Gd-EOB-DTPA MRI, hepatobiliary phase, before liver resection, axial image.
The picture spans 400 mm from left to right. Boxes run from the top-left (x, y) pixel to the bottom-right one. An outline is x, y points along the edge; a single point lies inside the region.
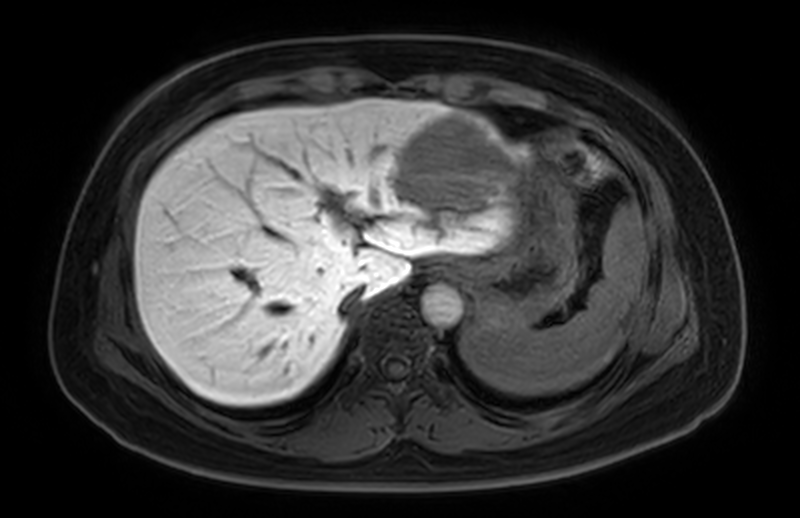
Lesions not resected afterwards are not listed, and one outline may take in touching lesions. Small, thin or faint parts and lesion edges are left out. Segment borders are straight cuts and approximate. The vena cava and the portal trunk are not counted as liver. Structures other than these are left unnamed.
Located structures:
- Liver: outline 362,98 435,102 481,118 506,146 521,144 525,165 509,239 487,253 410,257 411,271 401,281 363,303 364,288 352,287 337,304 343,331 331,359 297,393 247,405 200,395 154,347 138,309 134,244 150,180 180,146 228,116 327,108
- Spleen: outline 622,206 633,212 641,230 639,283 621,339 597,369 545,391 506,389 480,375 462,355 468,332 483,330 496,340 513,340 561,328 586,309 588,294 604,279 606,238
- Focal liver lesion: outline 450,112 459,112 487,128 499,147 515,160 517,173 491,194 481,213 450,215 438,209 437,215 430,217 419,207 402,205 400,198 388,189 388,170 394,152 404,147 410,134; located in segment II; longest diameter 66 mm here; hypointense relative to the liver